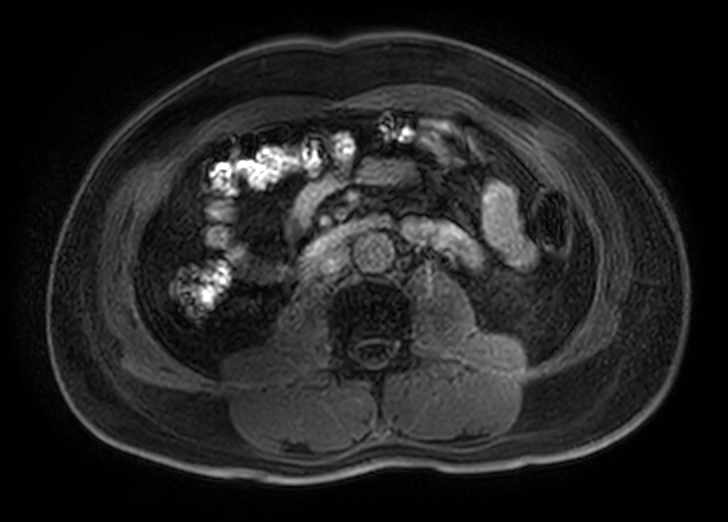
Gadoxetic acid (Gd-EOB-DTPA) enhanced liver MRI, hepatobiliary phase, transverse slice.
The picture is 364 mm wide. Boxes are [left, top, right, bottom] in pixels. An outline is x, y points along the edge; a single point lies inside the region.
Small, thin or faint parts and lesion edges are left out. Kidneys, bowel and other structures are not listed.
The right paraspinal musculature is seen at outline 332,388 353,388 367,404 363,427 341,451 314,451 305,439 282,439 279,449 262,449 242,437 232,421 232,404 244,394. The left paraspinal musculature is seen at outline 438,362 451,362 470,372 487,372 494,378 513,380 521,390 521,409 511,427 503,431 460,431 447,439 420,439 386,423 386,388 406,374 427,370.